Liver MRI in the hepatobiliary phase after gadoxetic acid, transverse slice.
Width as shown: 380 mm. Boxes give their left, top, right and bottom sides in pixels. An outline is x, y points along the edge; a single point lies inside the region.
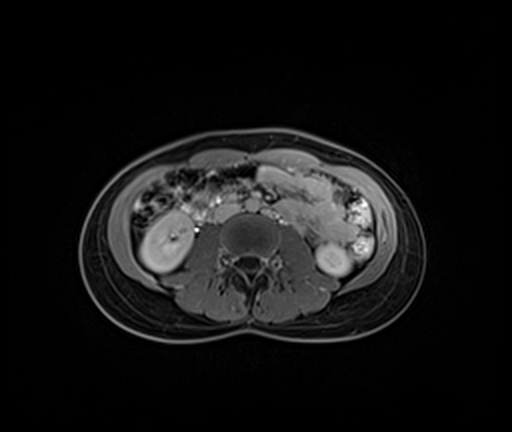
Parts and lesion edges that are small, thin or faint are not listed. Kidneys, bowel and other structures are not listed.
The right paraspinal muscle group lies at outline (194, 282) (217, 282) (217, 291) (220, 294) (226, 288) (233, 288) (241, 294) (245, 315) (231, 321) (218, 321) (210, 319) (203, 311) (192, 313) (184, 309) (176, 301) (176, 290). Left paraspinal muscle group: outline (286, 284) (305, 284) (329, 292) (329, 301) (325, 307) (317, 311) (308, 311) (307, 315) (300, 313) (293, 319) (283, 321) (260, 321) (256, 315) (256, 306) (260, 305) (260, 298) (264, 292) (268, 288) (285, 290).